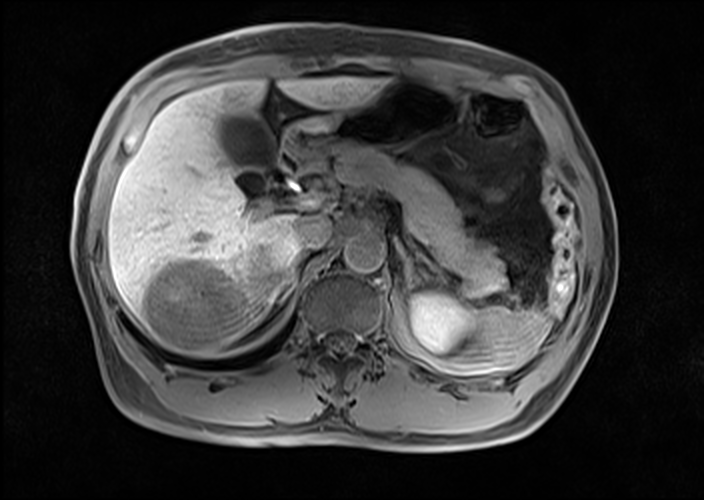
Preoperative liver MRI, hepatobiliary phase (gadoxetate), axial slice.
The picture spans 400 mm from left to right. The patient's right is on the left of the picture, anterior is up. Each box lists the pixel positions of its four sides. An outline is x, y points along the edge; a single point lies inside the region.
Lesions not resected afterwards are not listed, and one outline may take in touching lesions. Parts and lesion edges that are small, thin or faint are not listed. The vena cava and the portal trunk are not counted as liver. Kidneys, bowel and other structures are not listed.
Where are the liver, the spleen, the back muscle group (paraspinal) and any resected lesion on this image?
Liver: left=110, top=80, right=303, bottom=355 and left=276, top=76, right=391, bottom=109. The spleen lies at left=480, top=314, right=543, bottom=361. Right back muscle group (paraspinal): left=168, top=362, right=333, bottom=417. The left back muscle group (paraspinal) lies at left=344, top=368, right=507, bottom=427. The focal liver lesion occupies left=142, top=244, right=287, bottom=351, 85 mm across on this slice, hypointense to the surrounding liver.